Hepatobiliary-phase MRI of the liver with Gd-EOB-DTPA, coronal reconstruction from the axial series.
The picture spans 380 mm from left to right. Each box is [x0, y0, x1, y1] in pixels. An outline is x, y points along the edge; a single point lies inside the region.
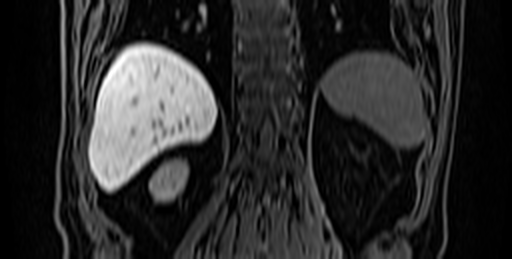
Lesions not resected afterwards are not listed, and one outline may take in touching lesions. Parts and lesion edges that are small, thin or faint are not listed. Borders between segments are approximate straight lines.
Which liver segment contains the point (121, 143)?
Segment VI.
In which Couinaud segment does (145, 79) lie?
Segment VII.
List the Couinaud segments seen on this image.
Segments VI and VII.